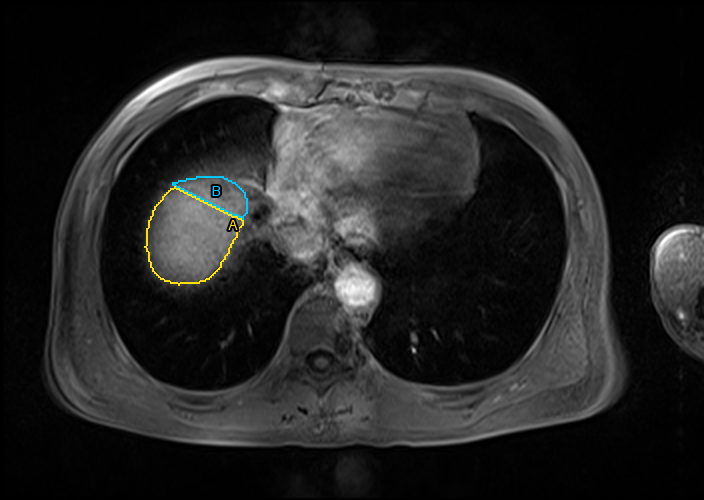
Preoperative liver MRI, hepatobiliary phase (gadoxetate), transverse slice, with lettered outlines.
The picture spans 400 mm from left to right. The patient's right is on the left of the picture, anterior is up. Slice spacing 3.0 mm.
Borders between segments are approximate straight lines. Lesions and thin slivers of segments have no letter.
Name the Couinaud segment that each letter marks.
A: segment VII
B: segment VIII